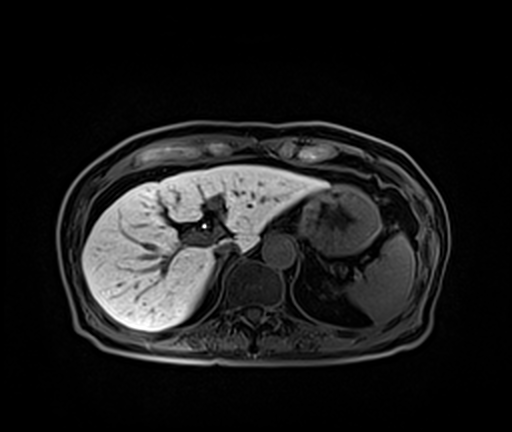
Hepatobiliary-phase MRI of the liver with Gd-EOB-DTPA, transverse slice.
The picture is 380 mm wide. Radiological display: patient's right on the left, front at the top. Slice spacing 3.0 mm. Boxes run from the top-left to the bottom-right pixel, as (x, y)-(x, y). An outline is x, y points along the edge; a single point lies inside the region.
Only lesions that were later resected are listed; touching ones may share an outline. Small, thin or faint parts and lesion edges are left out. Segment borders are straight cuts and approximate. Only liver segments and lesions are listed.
Segment I (caudate lobe) is seen at (246, 239). Segment III (left lateral section, inferior) is seen at (254, 194). Segment IV (left medial section) is seen at (184, 193). Segment V (right anterior section, inferior) lies at (134, 223). Segment VI (right posterior section, inferior) lies at (150, 291).